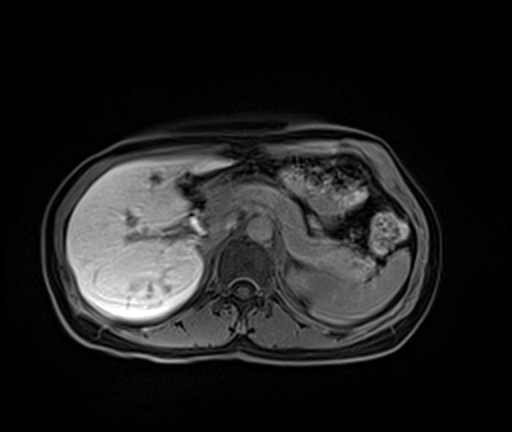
Liver MRI in the hepatobiliary phase after gadoxetic acid, transverse slice.
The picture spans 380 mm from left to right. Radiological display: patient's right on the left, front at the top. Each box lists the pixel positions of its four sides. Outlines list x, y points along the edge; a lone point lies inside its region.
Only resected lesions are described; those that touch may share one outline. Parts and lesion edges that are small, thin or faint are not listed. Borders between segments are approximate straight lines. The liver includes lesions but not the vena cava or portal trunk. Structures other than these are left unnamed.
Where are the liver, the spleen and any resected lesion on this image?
The liver lies at left=68, top=158, right=229, bottom=317. Spleen: outline (396, 252) (409, 254) (409, 269) (401, 287) (379, 313) (349, 323) (328, 323) (312, 317) (314, 306) (326, 294) (345, 290) (348, 284) (369, 282) (380, 273) (382, 266) (388, 265) (388, 258). The lesion is seen at left=148, top=172, right=165, bottom=185, lying in Couinaud segment IV, longest diameter 13 mm here, darker than the surrounding parenchyma.